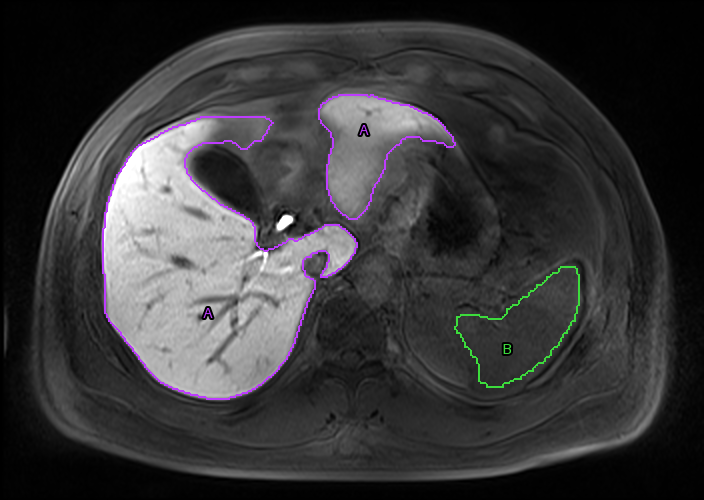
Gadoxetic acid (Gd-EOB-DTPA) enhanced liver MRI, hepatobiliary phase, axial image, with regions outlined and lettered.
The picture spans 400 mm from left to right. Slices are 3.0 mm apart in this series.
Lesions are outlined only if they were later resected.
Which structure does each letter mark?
A: liver
B: spleen